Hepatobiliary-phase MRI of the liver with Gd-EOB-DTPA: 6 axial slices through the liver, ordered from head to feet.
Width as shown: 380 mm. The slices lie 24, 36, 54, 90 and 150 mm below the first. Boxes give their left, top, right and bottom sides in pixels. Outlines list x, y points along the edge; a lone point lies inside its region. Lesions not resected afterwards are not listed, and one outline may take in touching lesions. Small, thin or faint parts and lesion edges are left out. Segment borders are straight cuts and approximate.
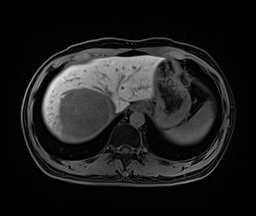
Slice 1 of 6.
Shows segments I, II, IV, VII and VIII. Hepatic lesion at left=58, top=90, right=111, bottom=139, lying in segment VII, partly also segment VIII, measuring 89 mm on this slice, hypointense relative to the liver.
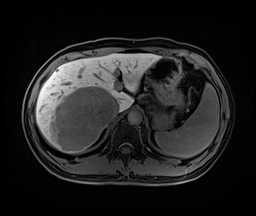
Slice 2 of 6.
Shows segments I, III, IV, VII and VIII. Hepatic lesion at left=50, top=87, right=117, bottom=150, located in segment VII, partly also segment VIII, measuring 112 mm on this slice, hypointense relative to the liver.
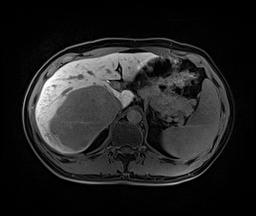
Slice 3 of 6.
Shows segments I, III, IV, VII and VIII. Hepatic lesion at left=49, top=85, right=118, bottom=150, lying in segment VII, partly also segment VIII, longest diameter 110 mm here, darker than the surrounding parenchyma.
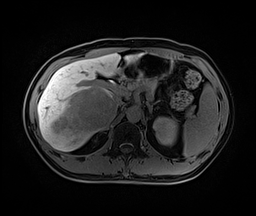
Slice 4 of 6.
Shows segments III, IV, V and VI. Hepatic lesion at left=52, top=88, right=115, bottom=134, lying in segment VI, extending into segment V, longest diameter 101 mm here, hypointense relative to the liver.
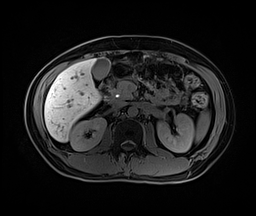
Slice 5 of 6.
Shows segments V and VI.
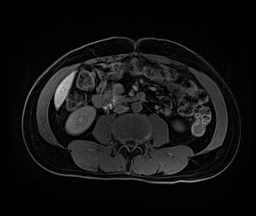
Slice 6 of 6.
Shows the liver.
Overall: hepatic lesion in segment VII with extension into segments VIII and VI, up to 115 mm across; later resected. Pathology result on record: hepatocellular carcinoma. Non-tumoral liver on pathology: fibrosis or cirrhosis.